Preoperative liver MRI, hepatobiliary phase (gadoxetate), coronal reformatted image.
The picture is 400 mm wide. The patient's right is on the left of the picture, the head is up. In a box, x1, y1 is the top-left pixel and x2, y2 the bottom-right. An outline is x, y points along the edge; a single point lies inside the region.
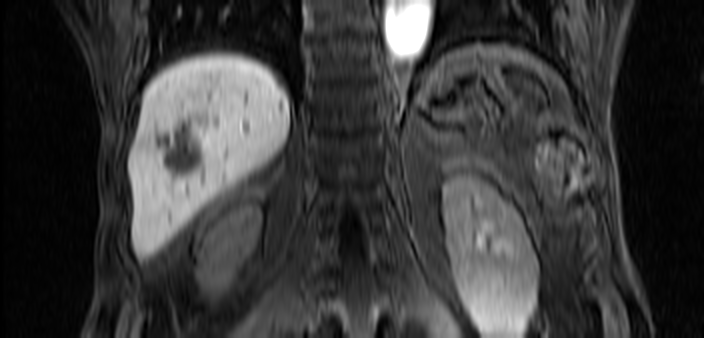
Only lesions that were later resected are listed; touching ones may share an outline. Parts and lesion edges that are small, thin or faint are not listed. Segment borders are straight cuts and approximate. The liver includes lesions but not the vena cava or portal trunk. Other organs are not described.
The liver is seen at x1=128 y1=53 x2=291 y2=258. Spleen: outline 509,74 526,74 533,85 539,85 541,93 545,96 545,98 523,99 522,96 524,91 516,88 516,85 520,83 520,80 518,78 509,78. The hepatic lesion occupies x1=154 y1=121 x2=203 y2=179, in segment VI, measuring 35 mm on this slice, hypointense relative to the liver.